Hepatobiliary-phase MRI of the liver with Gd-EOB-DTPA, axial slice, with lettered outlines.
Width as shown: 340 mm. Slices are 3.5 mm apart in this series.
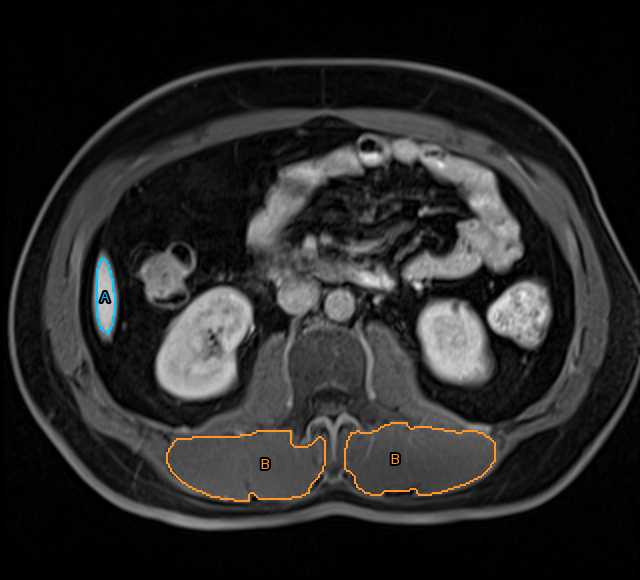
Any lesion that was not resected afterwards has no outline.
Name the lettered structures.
A: liver
B: paraspinal muscle group